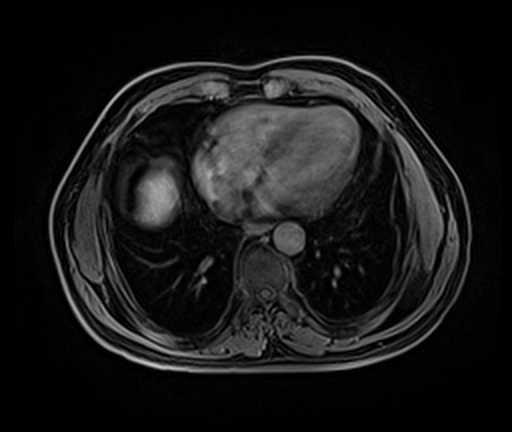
Gadoxetic acid (Gd-EOB-DTPA) enhanced liver MRI, hepatobiliary phase, transverse slice.
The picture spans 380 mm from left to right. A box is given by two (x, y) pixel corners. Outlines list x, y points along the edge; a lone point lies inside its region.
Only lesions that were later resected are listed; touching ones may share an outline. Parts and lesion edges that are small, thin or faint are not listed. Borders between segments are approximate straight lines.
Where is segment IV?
Outline (152, 168) (161, 168) (162, 170) (165, 170) (173, 178) (173, 181) (175, 182) (175, 185) (177, 187) (175, 185) (168, 185) (167, 183) (162, 183) (161, 181) (156, 181) (155, 179) (148, 179) (147, 177) (144, 177).
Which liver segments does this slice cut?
Segments IV and VIII.
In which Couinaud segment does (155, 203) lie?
Segment VIII.
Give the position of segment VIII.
(134, 178)-(179, 225).